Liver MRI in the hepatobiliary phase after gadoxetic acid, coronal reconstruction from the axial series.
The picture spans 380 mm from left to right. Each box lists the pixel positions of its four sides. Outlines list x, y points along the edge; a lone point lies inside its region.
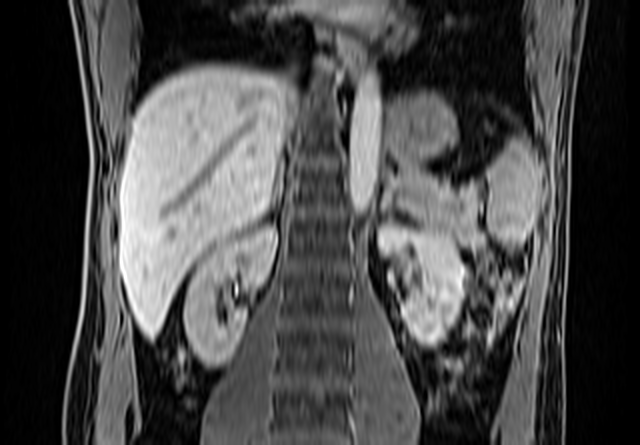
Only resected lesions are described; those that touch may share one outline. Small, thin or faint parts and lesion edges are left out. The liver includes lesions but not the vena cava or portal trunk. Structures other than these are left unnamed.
Located structures:
- Liver: left=118, top=61, right=285, bottom=343
- Spleen: left=490, top=137, right=537, bottom=242
No lesion that was later resected is cut by this slice.